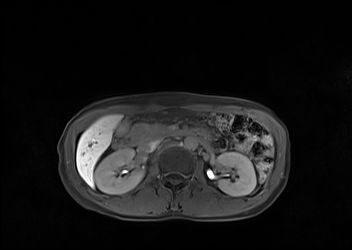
Gadoxetic acid (Gd-EOB-DTPA) enhanced liver MRI, hepatobiliary phase, axial slice.
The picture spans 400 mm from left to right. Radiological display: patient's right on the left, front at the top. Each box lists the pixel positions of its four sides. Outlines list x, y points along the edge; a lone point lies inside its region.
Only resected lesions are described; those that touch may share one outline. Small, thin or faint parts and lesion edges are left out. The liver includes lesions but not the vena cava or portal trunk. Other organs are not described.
{"liver": "outline (108, 114) (122, 114) (122, 118) (112, 129) (109, 145) (99, 155) (98, 159) (92, 167) (93, 188) (92, 188) (78, 171) (76, 163) (78, 143) (83, 133) (96, 120)", "right paraspinal muscle group (erector spinae)": "left=106, top=188, right=170, bottom=212", "left paraspinal muscle group (erector spinae)": "left=176, top=191, right=243, bottom=215"}
No lesion that was later resected is cut by this slice.